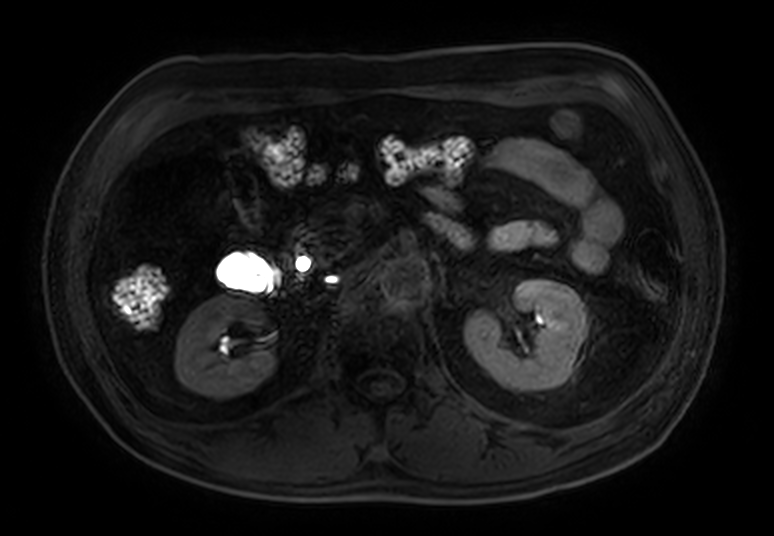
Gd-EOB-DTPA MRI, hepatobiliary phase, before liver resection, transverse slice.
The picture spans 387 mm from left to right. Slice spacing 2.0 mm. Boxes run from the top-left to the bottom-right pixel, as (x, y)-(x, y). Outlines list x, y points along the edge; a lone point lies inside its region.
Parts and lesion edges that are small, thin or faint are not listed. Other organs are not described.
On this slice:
- Right paraspinal muscle group: outline (324, 396) (349, 398) (373, 426) (373, 439) (357, 452) (357, 463) (351, 473) (313, 479) (264, 477) (238, 473) (212, 459) (212, 446) (220, 438) (245, 432)
- Left paraspinal muscle group: outline (408, 392) (425, 392) (444, 406) (475, 416) (490, 430) (503, 430) (514, 438) (547, 446) (553, 455) (547, 463) (523, 473) (418, 473) (398, 455) (386, 433) (388, 406)